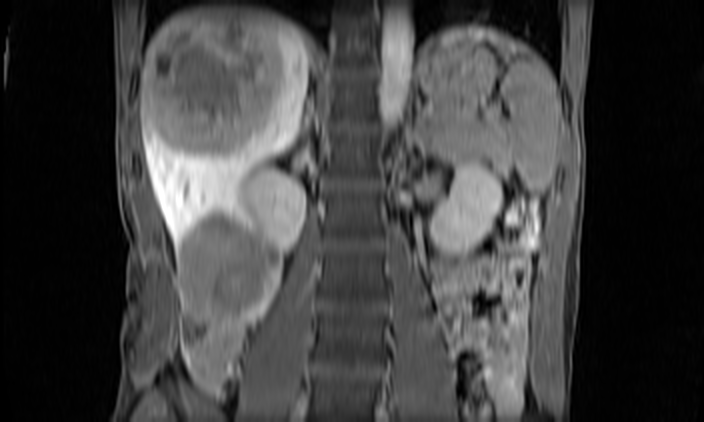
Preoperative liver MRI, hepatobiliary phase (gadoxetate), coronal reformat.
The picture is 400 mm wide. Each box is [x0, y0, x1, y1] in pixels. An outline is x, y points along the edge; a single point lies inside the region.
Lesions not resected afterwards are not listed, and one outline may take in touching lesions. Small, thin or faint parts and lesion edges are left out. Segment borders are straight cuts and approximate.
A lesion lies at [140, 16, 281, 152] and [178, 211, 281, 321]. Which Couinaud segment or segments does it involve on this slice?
Segment VII, partly also segment VI.
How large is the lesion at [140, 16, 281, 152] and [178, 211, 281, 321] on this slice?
About 94 mm (largest piece).
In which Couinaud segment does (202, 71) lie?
Segment VII.
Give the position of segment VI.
[142, 127, 299, 326].
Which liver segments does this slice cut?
Segments VI and VII.
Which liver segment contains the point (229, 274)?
Segment VI.